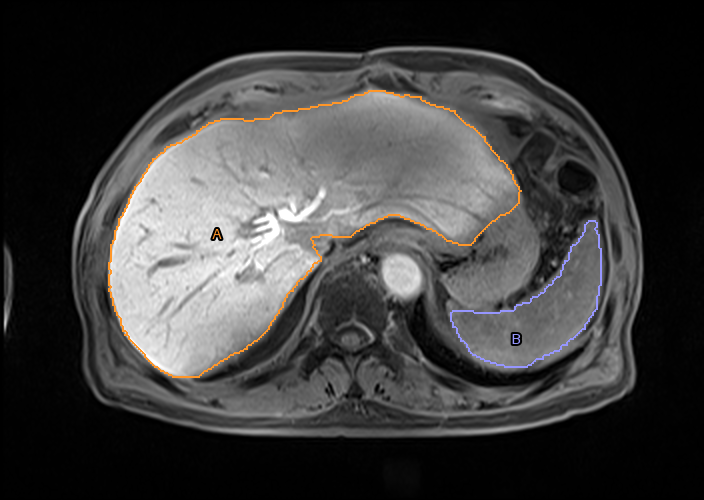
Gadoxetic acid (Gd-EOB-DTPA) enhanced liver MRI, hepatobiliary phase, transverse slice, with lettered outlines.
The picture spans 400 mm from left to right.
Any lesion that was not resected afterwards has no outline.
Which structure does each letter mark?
A: liver
B: spleen